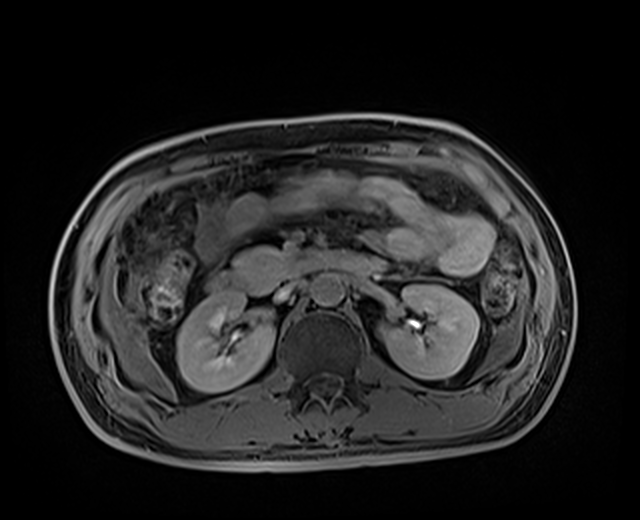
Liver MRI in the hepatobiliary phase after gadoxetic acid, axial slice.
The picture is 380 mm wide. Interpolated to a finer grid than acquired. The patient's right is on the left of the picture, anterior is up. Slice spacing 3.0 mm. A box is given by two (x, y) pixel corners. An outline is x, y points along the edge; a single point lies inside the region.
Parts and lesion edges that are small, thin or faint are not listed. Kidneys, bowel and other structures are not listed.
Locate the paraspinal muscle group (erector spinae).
The right paraspinal muscle group (erector spinae) lies at outline (250, 400) (283, 400) (283, 411) (290, 422) (301, 422) (310, 414) (319, 414) (323, 431) (312, 437) (304, 429) (305, 437) (298, 435) (295, 443) (272, 443) (265, 449) (182, 447) (164, 435) (166, 422) (188, 410) (239, 408). The left paraspinal muscle group (erector spinae) is seen at outline (388, 390) (440, 400) (489, 396) (497, 404) (497, 415) (483, 427) (453, 437) (350, 437) (353, 425) (346, 425) (341, 431) (336, 429) (336, 414) (344, 410) (369, 414) (374, 411) (370, 398).